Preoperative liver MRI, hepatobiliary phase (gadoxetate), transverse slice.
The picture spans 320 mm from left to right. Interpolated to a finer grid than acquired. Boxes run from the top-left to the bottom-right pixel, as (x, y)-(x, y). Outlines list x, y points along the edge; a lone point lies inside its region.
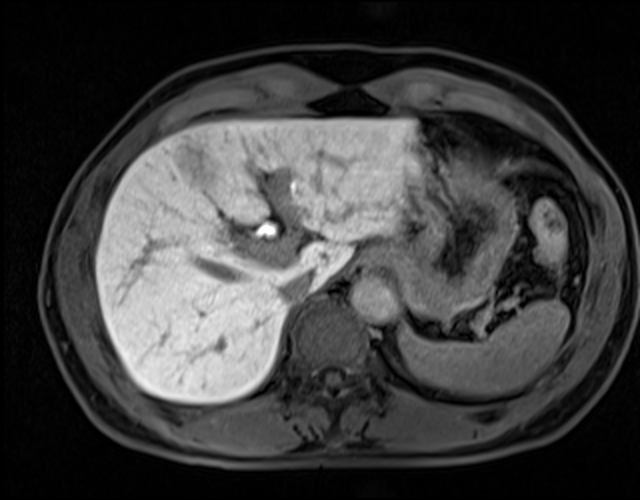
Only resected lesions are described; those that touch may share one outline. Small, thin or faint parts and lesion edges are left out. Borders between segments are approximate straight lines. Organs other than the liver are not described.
S1 is seen at (323, 258). S3: (350, 177). S4: (240, 163). S5: (159, 222). S6 lies at (190, 343).
This slice passes through no resected lesion.